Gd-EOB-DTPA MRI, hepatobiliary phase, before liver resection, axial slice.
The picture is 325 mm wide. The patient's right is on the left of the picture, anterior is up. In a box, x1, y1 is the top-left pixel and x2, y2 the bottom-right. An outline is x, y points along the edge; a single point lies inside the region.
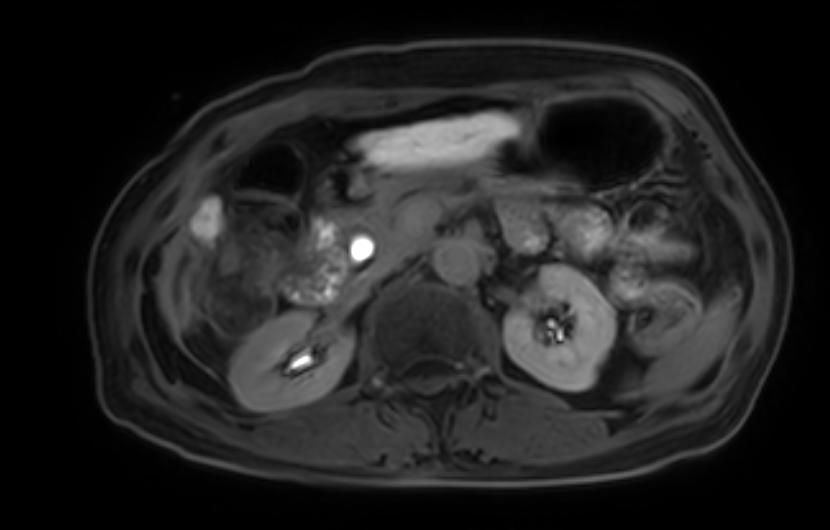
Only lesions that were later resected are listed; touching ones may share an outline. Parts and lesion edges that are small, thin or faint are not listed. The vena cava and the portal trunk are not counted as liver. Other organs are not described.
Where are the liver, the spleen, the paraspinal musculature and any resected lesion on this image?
Liver: outline 484,113 507,116 516,123 517,129 511,136 470,159 420,165 387,165 372,160 361,143 365,136 374,132. The spleen is seen at outline 721,301 731,306 733,319 711,361 679,384 667,389 651,389 648,375 653,365 675,353 692,333 704,325 704,318. The right paraspinal musculature lies at (353, 436). The left paraspinal musculature is seen at outline 469,408 477,408 479,417 491,423 497,420 498,408 519,408 539,419 597,421 604,440 585,453 555,461 514,463 497,454 486,459 482,447 474,452 457,448 453,438 463,410. The focal liver lesion occupies outline 183,224 215,256 207,266 193,323 184,334 176,335 167,320 159,281 166,252, measuring 44 mm on this slice.